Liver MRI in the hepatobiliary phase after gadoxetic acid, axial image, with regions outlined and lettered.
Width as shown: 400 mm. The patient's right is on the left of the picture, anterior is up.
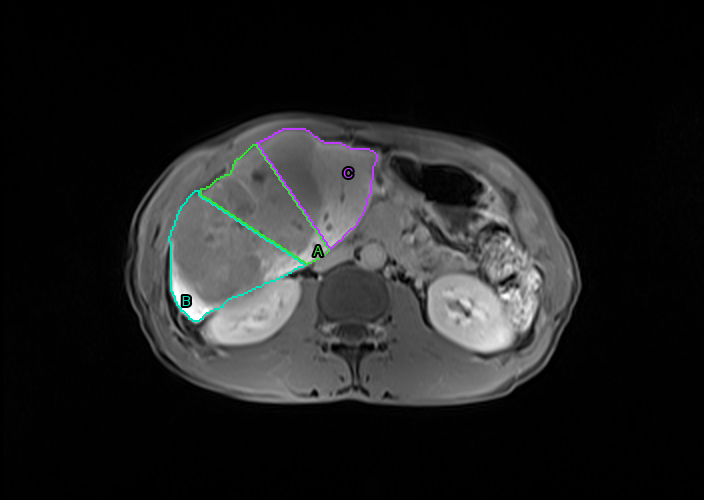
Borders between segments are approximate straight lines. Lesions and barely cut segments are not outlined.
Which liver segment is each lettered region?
A: segment V
B: segment VI
C: segment IV